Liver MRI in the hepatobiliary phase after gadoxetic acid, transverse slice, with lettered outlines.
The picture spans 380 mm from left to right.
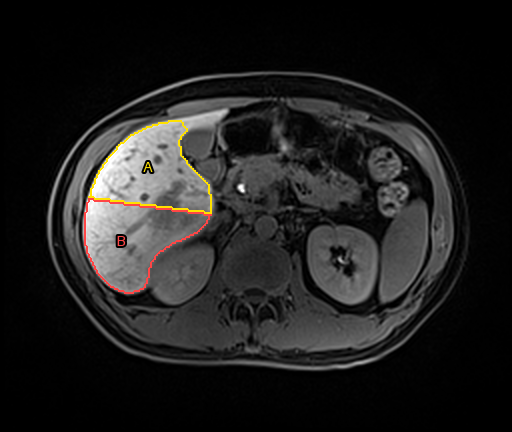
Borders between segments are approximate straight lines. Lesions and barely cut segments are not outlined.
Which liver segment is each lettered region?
A: segment 5
B: segment 6